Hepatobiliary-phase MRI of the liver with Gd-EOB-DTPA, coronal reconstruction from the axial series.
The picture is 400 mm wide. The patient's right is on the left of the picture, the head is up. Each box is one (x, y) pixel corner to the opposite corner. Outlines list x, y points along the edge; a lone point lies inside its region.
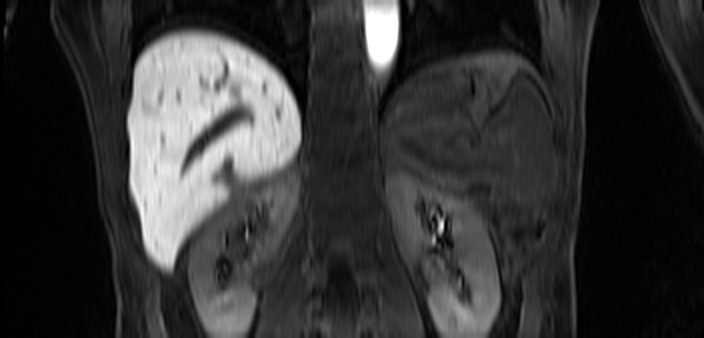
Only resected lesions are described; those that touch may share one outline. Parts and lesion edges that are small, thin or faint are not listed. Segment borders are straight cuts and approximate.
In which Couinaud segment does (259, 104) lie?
Couinaud segment VII.
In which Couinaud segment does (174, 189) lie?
Couinaud segment VI.
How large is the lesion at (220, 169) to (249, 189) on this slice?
About 19 mm.
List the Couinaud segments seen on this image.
Couinaud segments V, VI, VII and VIII.
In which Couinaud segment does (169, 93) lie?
Couinaud segment VIII.
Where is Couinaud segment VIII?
Outline 147,42 166,42 165,51 181,58 208,58 211,63 223,64 215,77 221,80 227,98 220,110 201,117 202,126 187,126 185,136 130,136 126,120 132,93 130,75 134,59.